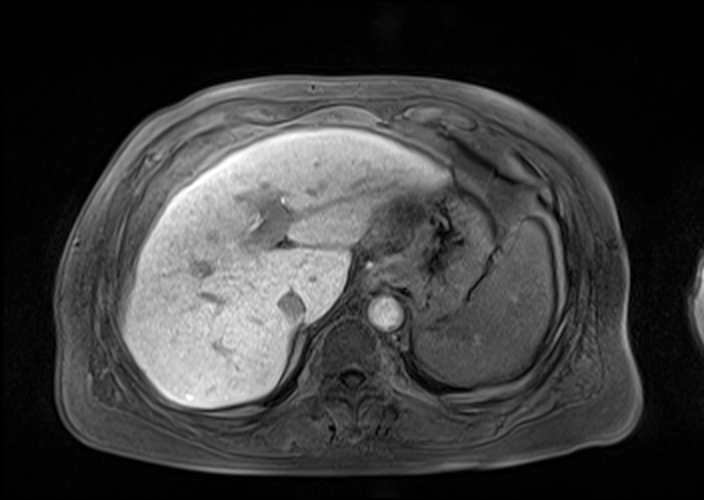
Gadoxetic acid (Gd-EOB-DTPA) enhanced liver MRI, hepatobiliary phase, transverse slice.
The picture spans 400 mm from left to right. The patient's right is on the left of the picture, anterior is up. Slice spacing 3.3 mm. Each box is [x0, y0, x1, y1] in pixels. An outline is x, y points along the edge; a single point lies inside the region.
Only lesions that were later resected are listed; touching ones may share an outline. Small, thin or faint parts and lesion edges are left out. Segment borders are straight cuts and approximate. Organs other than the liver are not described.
{"Couinaud segment I": "(317, 274)", "Couinaud segment II": "(324, 186)", "Couinaud segment IV": "(226, 204)", "Couinaud segment VII": "(200, 353)", "Couinaud segment VIII": "(176, 262)"}
No resected lesion lies on this slice.